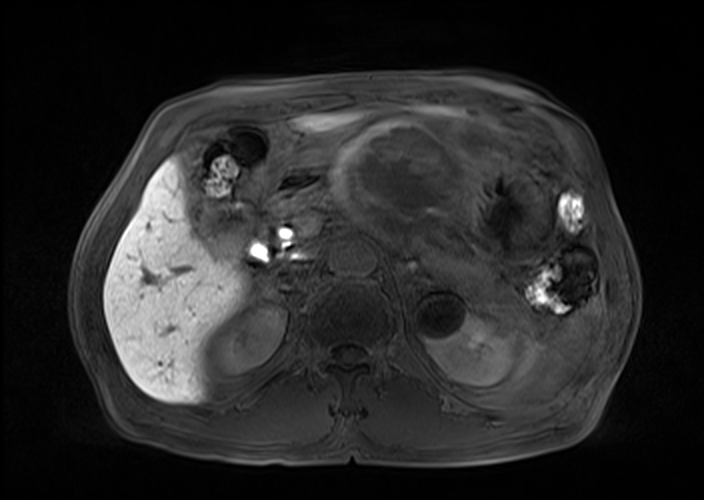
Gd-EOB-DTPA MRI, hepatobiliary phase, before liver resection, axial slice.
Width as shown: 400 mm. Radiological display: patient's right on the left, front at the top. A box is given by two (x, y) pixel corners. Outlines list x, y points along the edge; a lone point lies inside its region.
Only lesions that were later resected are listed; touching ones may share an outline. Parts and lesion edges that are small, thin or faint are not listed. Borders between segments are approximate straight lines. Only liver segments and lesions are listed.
Segment III (left lateral section, inferior): outline (414, 102) (489, 112) (509, 130) (515, 155) (494, 167) (446, 147) (455, 164) (451, 193) (429, 219) (411, 229) (356, 223) (338, 205) (328, 174) (358, 126) (306, 131) (296, 118). Segment IV (left medial section) lies at outline (180, 146) (185, 148) (185, 157) (183, 158) (183, 167) (185, 168) (185, 183) (175, 173) (172, 173) (165, 167) (162, 167) (162, 162) (167, 160) (168, 156). Segment V (right anterior section, inferior) occupies outline (158, 168) (175, 174) (187, 186) (193, 229) (212, 254) (227, 260) (235, 268) (241, 283) (104, 301) (102, 288) (110, 256) (138, 209) (144, 188). Segment VI (right posterior section, inferior) is seen at outline (230, 284) (241, 284) (237, 299) (207, 330) (197, 348) (195, 367) (201, 397) (195, 403) (168, 403) (134, 385) (114, 349) (104, 302). The hepatic lesion lies at outline (454, 110) (503, 126) (515, 142) (513, 159) (494, 167) (446, 147) (455, 171) (439, 207) (385, 227) (346, 207) (342, 170) (360, 140) (392, 126) (415, 128) (426, 116) (449, 116), located in segment III, measuring 103 mm on this slice, darker than the surrounding parenchyma.